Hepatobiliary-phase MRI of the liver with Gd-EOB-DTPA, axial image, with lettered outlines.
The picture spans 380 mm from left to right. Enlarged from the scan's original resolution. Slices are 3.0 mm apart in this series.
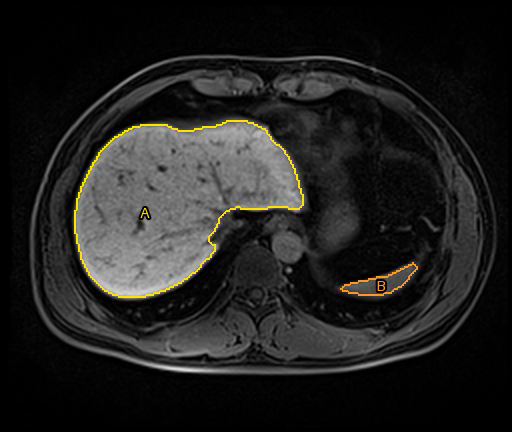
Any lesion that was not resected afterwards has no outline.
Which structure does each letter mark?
A: liver
B: spleen